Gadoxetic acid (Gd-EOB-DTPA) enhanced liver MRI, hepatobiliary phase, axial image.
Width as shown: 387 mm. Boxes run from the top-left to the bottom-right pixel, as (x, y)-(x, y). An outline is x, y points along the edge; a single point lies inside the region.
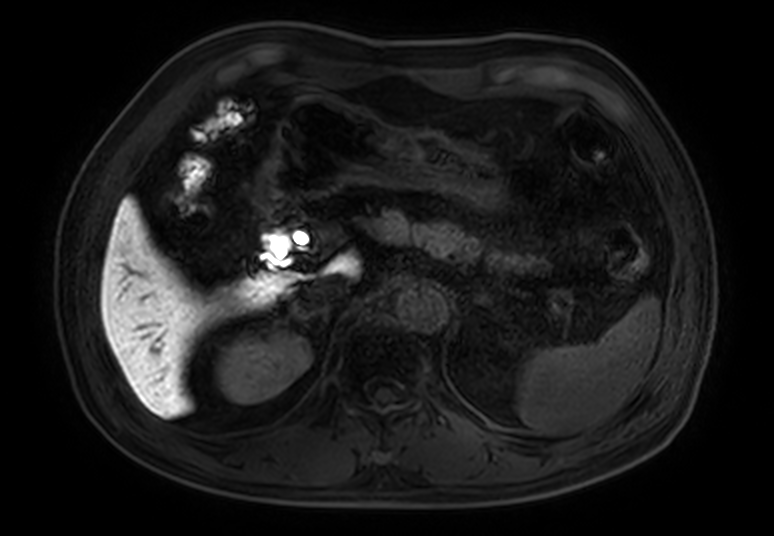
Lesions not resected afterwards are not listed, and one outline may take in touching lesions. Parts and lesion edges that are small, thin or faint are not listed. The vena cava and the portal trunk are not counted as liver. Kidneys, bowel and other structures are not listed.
Liver: outline (130, 194) (145, 241) (157, 261) (178, 280) (191, 284) (198, 298) (209, 300) (222, 288) (272, 270) (287, 274) (290, 280) (292, 274) (301, 278) (288, 285) (277, 301) (199, 328) (189, 344) (179, 378) (189, 409) (167, 419) (150, 413) (132, 393) (110, 351) (102, 317) (110, 234). Spleen: (518, 298)-(659, 431).
This slice passes through no resected lesion.